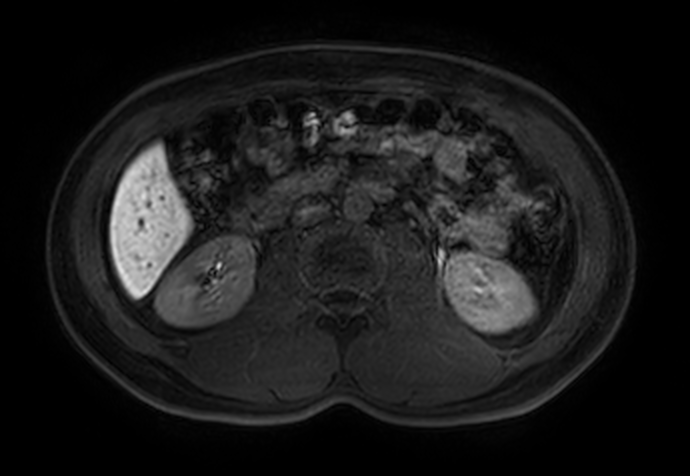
Gd-EOB-DTPA MRI, hepatobiliary phase, before liver resection, axial image.
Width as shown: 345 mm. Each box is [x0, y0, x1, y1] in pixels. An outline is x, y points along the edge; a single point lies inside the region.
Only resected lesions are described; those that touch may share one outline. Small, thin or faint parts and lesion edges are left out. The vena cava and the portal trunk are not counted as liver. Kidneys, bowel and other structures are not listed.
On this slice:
- Liver: outline 154,146 163,150 167,175 187,214 187,233 153,285 136,297 124,285 114,261 110,237 112,210 124,174
- Right back muscle group (paraspinal): outline 292,322 299,324 294,336 323,338 333,352 335,367 331,377 313,391 282,397 268,387 271,395 267,397 244,397 218,391 190,371 186,356 198,344 251,342 263,338 276,326
- Left back muscle group (paraspinal): outline 390,322 399,322 436,346 454,350 475,348 493,354 499,360 493,383 465,399 423,405 412,405 407,399 386,401 374,397 350,369 348,356 356,342 387,334